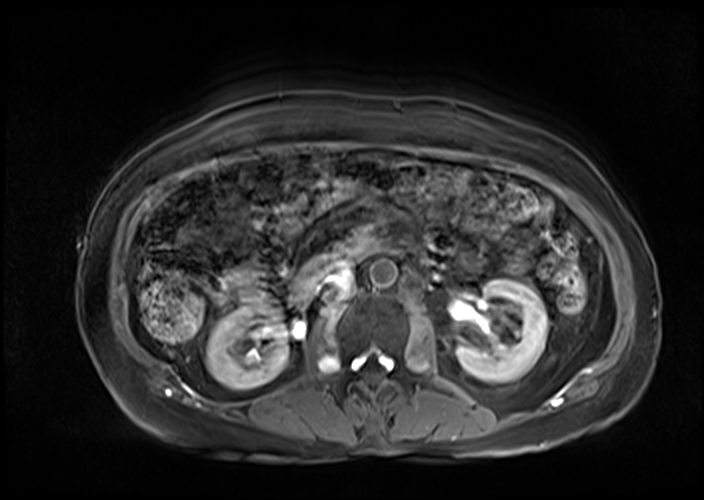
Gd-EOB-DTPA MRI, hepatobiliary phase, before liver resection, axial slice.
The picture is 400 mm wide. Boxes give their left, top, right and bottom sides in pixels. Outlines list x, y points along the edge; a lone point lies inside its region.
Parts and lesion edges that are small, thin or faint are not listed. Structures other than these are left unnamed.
The right paraspinal muscle group (erector spinae) occupies left=252, top=388, right=367, bottom=443. The left paraspinal muscle group (erector spinae) occupies left=384, top=390, right=495, bottom=439.